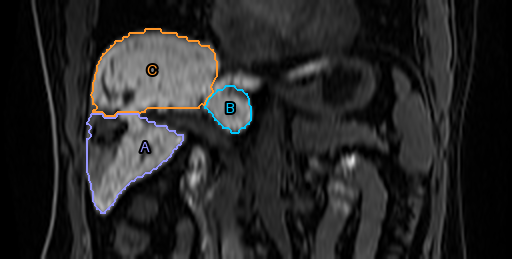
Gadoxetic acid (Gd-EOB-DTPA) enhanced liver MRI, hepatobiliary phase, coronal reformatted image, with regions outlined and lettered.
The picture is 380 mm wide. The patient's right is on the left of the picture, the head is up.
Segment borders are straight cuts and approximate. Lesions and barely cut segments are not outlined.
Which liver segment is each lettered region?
A: segment V (right anterior section, inferior)
B: segment I (caudate lobe)
C: segment VIII (right anterior section, superior)